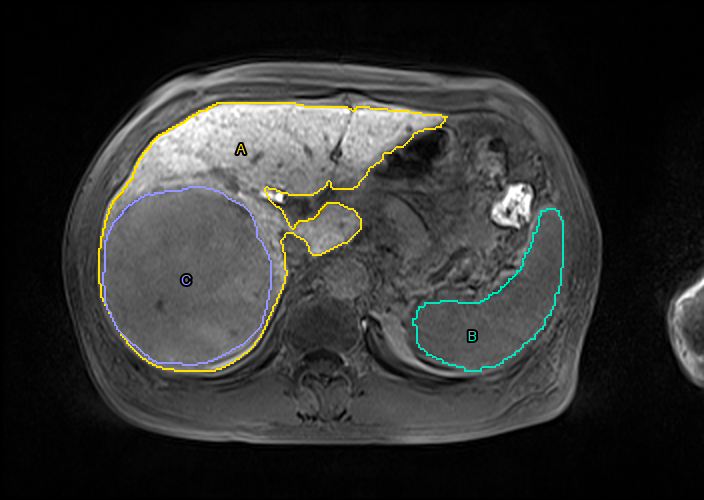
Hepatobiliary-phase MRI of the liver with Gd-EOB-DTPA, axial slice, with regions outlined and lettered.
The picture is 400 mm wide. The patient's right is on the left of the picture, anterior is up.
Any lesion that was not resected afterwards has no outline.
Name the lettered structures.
A: liver
B: spleen
C: liver lesion (later resected)